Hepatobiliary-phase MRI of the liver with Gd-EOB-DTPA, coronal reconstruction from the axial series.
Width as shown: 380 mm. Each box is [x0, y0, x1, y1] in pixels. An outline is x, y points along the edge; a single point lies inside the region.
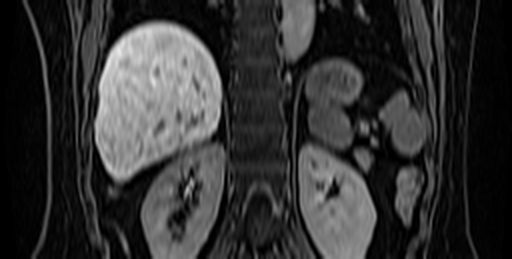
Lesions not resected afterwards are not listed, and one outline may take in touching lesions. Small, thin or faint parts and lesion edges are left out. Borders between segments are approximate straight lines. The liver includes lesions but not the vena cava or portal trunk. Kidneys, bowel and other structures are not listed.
Liver: [96, 24, 221, 181]. The spleen is seen at [310, 106, 349, 145] and [382, 89, 425, 157].
No lesion that was later resected is cut by this slice.